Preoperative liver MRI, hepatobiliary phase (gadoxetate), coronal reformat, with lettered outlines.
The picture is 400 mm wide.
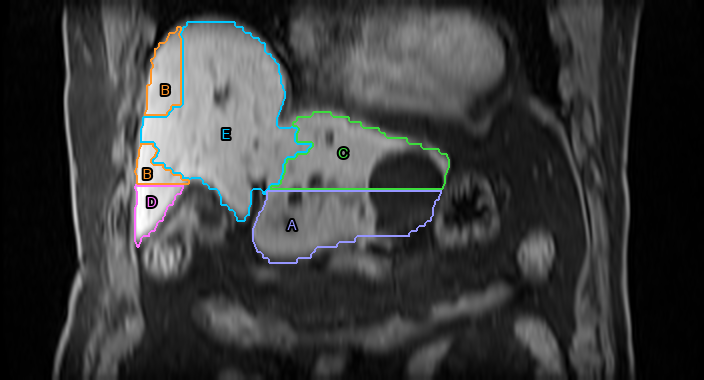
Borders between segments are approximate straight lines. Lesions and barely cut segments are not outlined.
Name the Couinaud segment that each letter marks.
A: Couinaud segment III
B: Couinaud segment VIII
C: Couinaud segment II
D: Couinaud segment V
E: Couinaud segment IV